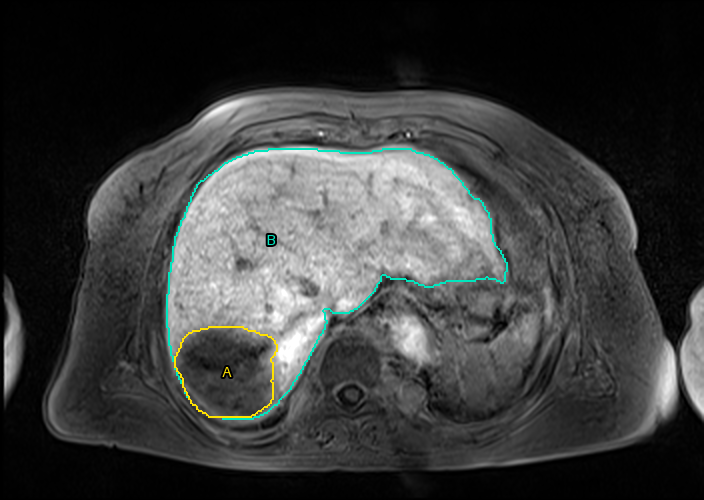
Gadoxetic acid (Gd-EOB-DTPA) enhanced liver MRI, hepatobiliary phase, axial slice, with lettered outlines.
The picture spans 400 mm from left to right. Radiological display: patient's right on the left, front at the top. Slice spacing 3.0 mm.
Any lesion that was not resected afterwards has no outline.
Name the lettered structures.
A: lesion (later resected)
B: liver